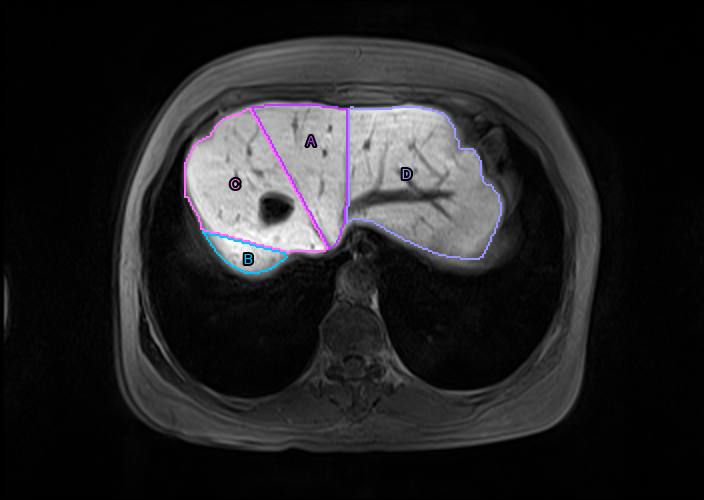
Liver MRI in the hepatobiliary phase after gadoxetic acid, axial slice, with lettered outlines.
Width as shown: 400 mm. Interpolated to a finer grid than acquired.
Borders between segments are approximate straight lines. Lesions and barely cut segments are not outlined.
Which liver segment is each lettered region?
A: segment 4
B: segment 7
C: segment 8
D: segment 2